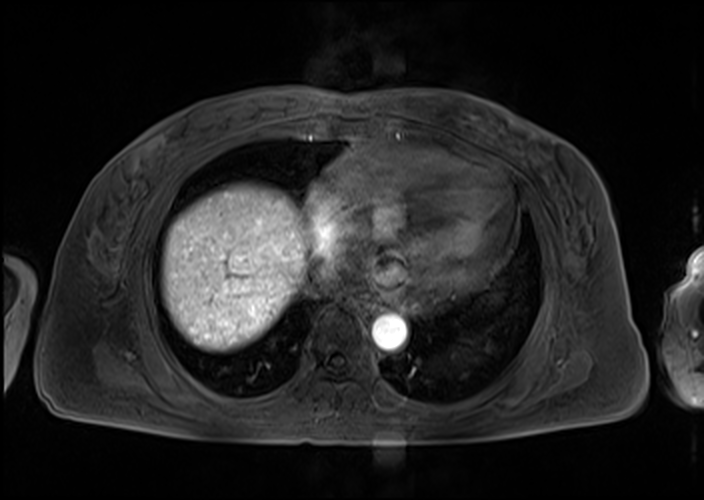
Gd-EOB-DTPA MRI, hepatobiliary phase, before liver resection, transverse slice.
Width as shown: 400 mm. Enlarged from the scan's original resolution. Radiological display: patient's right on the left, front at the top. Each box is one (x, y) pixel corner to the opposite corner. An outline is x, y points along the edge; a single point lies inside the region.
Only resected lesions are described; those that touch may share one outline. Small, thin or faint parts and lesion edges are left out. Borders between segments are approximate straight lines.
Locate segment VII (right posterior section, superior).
Outline 292,288 301,289 273,327 253,343 229,353 212,353 192,345 178,333 168,315 168,310 277,294.
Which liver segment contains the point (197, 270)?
Segment VIII (right anterior section, superior).
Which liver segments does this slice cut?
Segments IV, VII and VIII.
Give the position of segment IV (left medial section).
Outline 240,178 273,182 291,196 307,232 305,281 174,219 200,194.
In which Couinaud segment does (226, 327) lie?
Segment VII (right posterior section, superior).